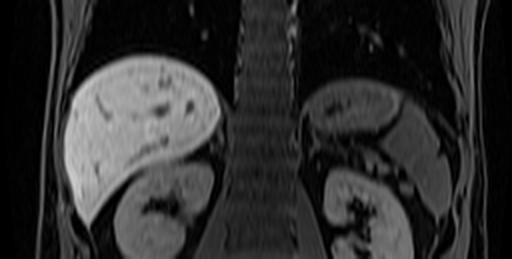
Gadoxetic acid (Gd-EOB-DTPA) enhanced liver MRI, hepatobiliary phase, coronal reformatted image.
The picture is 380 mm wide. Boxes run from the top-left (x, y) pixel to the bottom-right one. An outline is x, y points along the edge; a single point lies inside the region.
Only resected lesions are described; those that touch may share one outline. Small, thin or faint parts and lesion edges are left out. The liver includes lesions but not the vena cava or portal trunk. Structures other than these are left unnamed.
The liver is seen at (64, 57) to (219, 226). The spleen lies at (390, 105) to (451, 213).